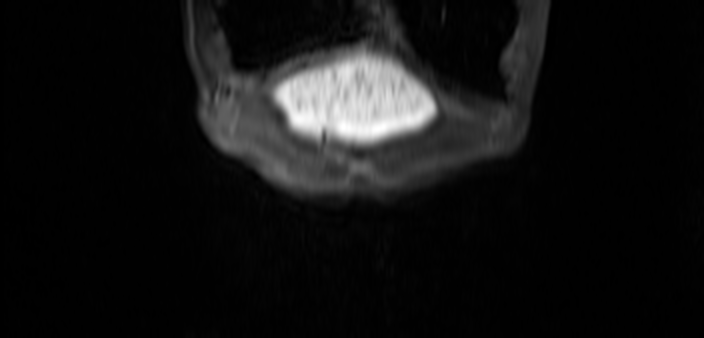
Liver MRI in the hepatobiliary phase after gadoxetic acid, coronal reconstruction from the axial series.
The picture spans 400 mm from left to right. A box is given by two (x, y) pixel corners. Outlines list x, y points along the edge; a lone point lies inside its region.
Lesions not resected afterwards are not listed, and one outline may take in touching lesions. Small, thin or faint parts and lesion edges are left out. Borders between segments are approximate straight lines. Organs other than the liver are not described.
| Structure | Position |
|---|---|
| segment II (left lateral section, superior) | outline (358, 53) (396, 53) (409, 74) (425, 80) (433, 99) (340, 99) (342, 91) (348, 90) (358, 77) |
| segment III (left lateral section, inferior) | (326, 100)-(435, 142) |
| segment IV (left medial section) | outline (337, 53) (357, 53) (357, 77) (333, 101) (331, 125) (323, 128) (319, 141) (301, 142) (300, 131) (284, 130) (288, 122) (276, 109) (270, 91) (299, 69) (336, 63) |
No resected lesion lies on this slice.